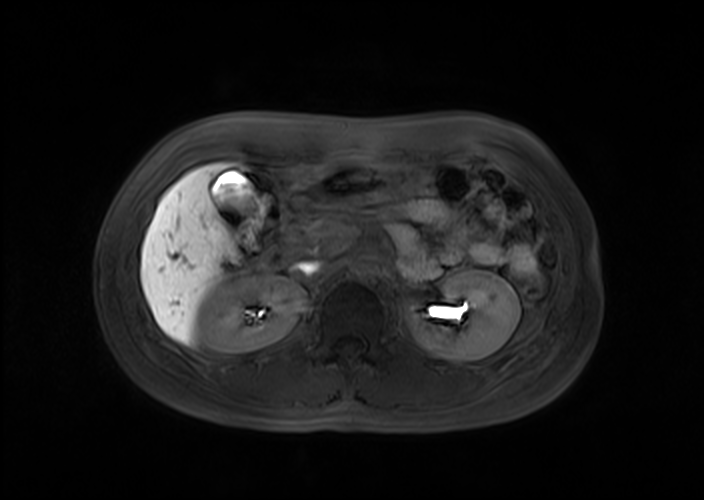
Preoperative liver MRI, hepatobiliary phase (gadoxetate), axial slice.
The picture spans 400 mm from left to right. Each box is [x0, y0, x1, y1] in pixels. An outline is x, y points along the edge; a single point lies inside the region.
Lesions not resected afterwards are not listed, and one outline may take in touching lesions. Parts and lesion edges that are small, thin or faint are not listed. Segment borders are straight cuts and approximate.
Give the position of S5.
[140, 164, 229, 307].
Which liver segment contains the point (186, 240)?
S5.
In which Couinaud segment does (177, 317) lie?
S6.
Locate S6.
Outline 204,284 213,284 213,287 197,306 195,347 172,341 154,319 152,308.
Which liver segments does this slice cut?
S5 and S6.